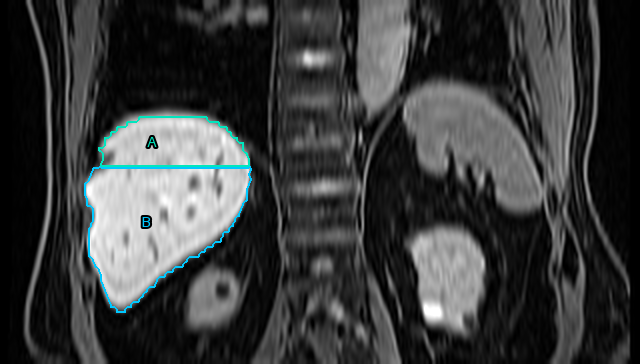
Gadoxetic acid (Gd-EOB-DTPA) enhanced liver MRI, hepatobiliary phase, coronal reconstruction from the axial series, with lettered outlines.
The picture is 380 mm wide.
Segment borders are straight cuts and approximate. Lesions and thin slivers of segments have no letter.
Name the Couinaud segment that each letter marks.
A: Couinaud segment VII
B: Couinaud segment VI